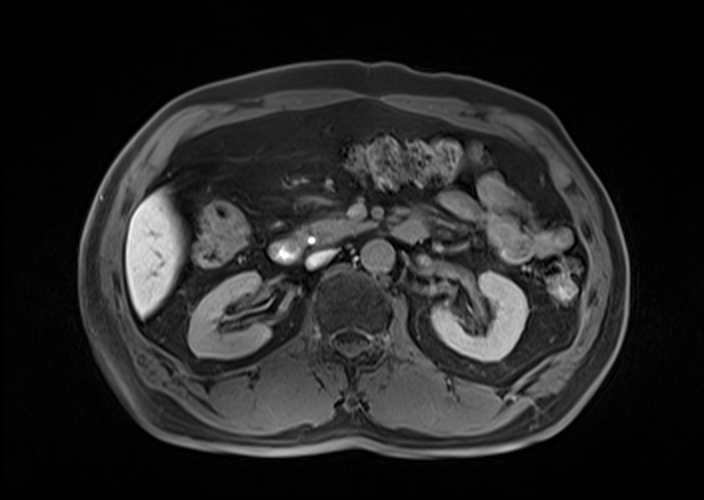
Gd-EOB-DTPA MRI, hepatobiliary phase, before liver resection, axial slice.
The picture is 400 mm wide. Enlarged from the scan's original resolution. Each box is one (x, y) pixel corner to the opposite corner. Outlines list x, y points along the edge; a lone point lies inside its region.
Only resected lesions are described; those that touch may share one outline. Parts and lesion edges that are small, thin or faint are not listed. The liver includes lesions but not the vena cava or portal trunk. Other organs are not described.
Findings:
- Liver: (126, 192) to (179, 319)
- Right paraspinal muscle group: (208, 360) to (343, 429)
- Left paraspinal muscle group: (358, 364) to (499, 431)